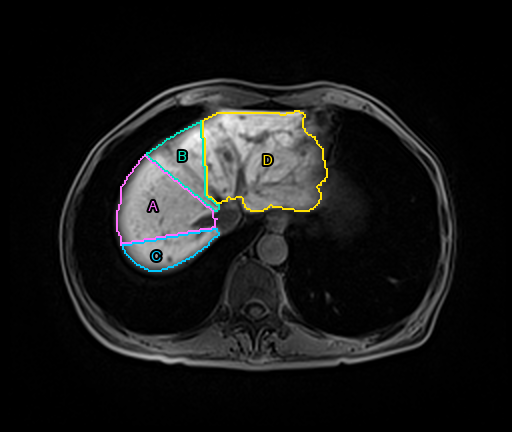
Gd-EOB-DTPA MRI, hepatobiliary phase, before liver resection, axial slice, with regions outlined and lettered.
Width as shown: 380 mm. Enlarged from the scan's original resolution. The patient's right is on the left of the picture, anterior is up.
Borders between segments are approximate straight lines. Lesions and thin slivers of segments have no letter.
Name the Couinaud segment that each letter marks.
A: Couinaud segment VIII
B: Couinaud segment IV
C: Couinaud segment VII
D: Couinaud segment II